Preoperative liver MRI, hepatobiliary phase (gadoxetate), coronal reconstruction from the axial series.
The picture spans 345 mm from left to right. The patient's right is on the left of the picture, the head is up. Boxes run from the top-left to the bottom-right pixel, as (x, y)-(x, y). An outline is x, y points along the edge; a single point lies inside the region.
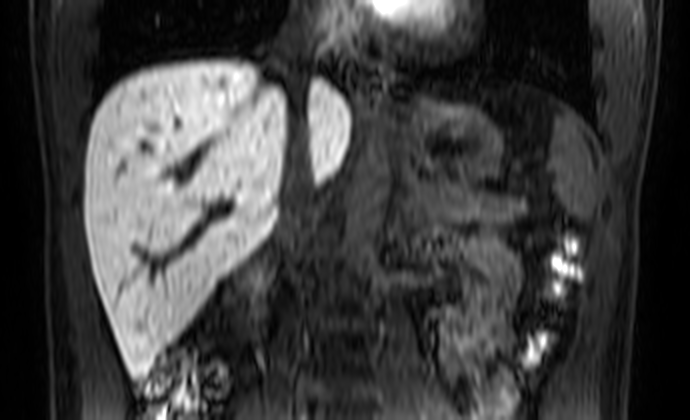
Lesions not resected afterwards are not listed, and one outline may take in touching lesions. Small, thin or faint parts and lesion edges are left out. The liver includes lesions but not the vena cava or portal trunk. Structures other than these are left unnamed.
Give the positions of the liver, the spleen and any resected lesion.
Liver: outline (173, 60) (234, 60) (256, 68) (263, 82) (276, 88) (285, 101) (283, 162) (269, 230) (246, 255) (215, 277) (191, 318) (168, 343) (161, 345) (145, 374) (131, 375) (104, 306) (88, 246) (88, 141) (100, 105) (117, 84) (143, 68) (170, 64) and outline (315, 80) (324, 80) (343, 97) (351, 121) (345, 154) (337, 170) (326, 179) (316, 178) (308, 158) (306, 97). The spleen occupies outline (561, 116) (581, 117) (583, 122) (579, 126) (591, 157) (591, 210) (581, 218) (564, 206) (552, 166) (552, 137).
No resected lesion lies on this slice.